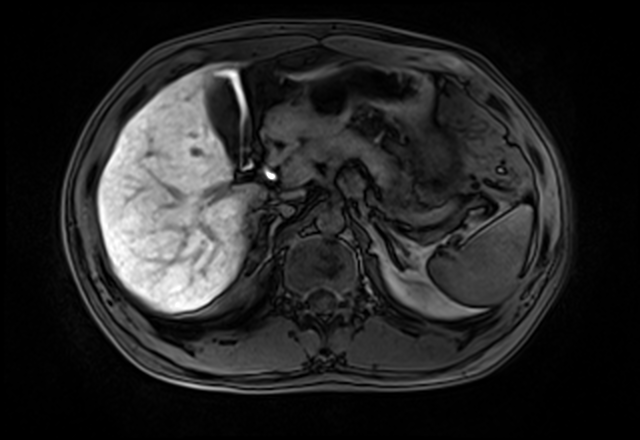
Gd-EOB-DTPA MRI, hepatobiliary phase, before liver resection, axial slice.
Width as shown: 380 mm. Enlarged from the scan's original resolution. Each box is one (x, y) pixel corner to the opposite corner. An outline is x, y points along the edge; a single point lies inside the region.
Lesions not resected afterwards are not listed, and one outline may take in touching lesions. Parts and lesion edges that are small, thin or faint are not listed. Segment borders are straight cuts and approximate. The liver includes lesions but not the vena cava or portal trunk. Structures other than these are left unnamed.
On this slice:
- Liver: outline 198,70 209,70 209,79 203,86 203,103 211,131 221,142 231,166 229,181 218,185 211,195 214,200 237,198 241,206 241,255 235,275 207,303 193,309 164,311 134,293 116,273 102,235 98,188 126,124 166,86
- Spleen: outline 518,204 527,204 531,208 531,231 525,261 509,295 495,305 472,305 460,301 434,283 430,273 434,258 457,256 480,232 508,212 513,212
- Right paraspinal musculature: outline 280,318 285,318 298,330 313,330 319,338 319,349 315,353 304,349 305,359 295,367 234,367 206,363 198,357 206,344 233,346 240,340 261,334
- Left paraspinal musculature: outline 374,318 404,336 435,336 451,342 455,351 437,367 368,367 352,365 348,361 347,349 330,349 330,336 336,330 347,330 351,342 358,330
No resected lesion lies on this slice.